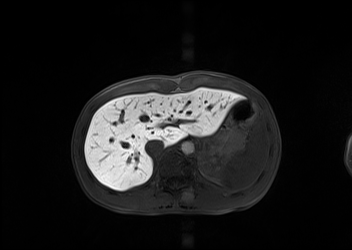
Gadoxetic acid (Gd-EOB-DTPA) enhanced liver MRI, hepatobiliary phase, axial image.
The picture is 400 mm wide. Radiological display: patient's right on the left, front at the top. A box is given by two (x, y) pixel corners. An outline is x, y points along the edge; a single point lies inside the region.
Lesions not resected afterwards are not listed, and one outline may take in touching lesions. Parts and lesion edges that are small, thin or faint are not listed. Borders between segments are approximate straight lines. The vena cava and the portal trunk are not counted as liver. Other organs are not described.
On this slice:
- Liver: outline (202, 87) (232, 91) (243, 95) (246, 99) (236, 103) (228, 111) (220, 126) (209, 135) (188, 134) (168, 146) (165, 146) (159, 139) (150, 140) (145, 145) (145, 150) (151, 159) (152, 165) (148, 179) (141, 185) (122, 190) (113, 189) (93, 174) (85, 157) (86, 133) (93, 113) (103, 103) (125, 95) (180, 94) (189, 93)
- Spleen: outline (259, 127) (262, 128) (266, 138) (262, 162) (250, 181) (235, 186) (226, 175) (234, 169) (235, 164) (246, 154) (254, 131)
No lesion that was later resected is cut by this slice.